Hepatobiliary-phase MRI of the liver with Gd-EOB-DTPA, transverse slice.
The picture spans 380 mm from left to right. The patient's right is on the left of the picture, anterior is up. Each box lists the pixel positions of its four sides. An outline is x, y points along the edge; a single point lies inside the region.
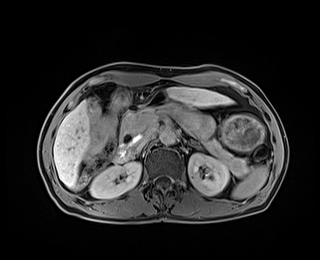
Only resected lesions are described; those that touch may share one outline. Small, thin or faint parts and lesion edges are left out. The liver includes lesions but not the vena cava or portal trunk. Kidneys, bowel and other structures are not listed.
Liver: left=54, top=99, right=90, bottom=190 and left=166, top=87, right=236, bottom=107. Spleen: outline (261, 168) (265, 169) (266, 173) (263, 181) (258, 188) (253, 193) (243, 198) (234, 197) (233, 193) (236, 188) (237, 188) (245, 179) (247, 179) (251, 174). The right back muscle group (paraspinal) occupies left=94, top=194, right=159, bottom=217. The left back muscle group (paraspinal) lies at left=165, top=194, right=234, bottom=216.
No resected lesion lies on this slice.